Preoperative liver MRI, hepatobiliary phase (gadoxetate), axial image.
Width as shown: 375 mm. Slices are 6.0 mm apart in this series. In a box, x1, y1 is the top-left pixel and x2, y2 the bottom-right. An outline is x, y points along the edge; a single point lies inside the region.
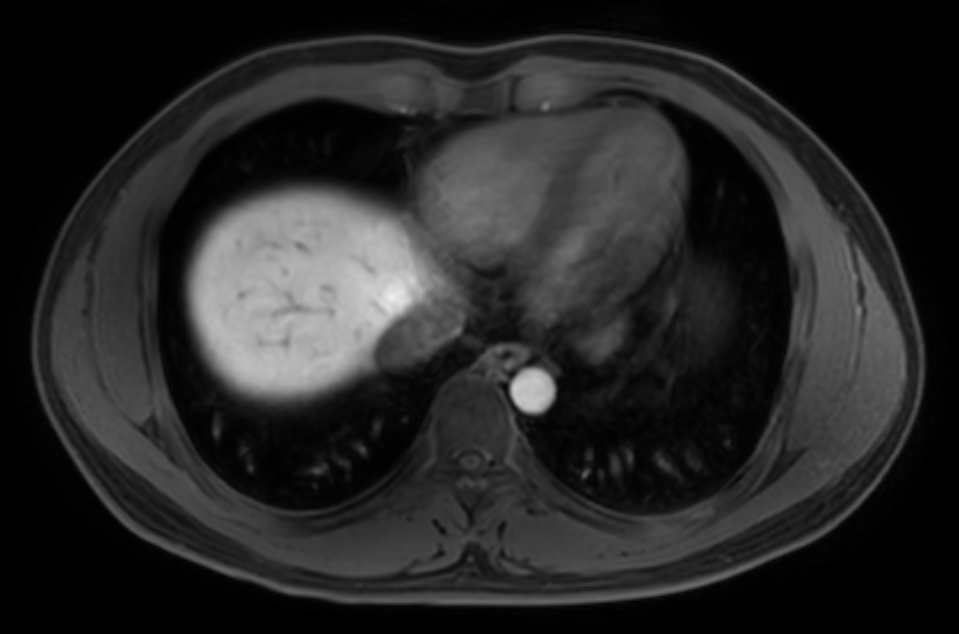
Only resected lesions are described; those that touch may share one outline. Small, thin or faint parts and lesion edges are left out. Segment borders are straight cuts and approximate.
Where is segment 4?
Outline 292,191 346,198 390,221 406,239 415,262 417,289 406,305 393,314 267,202.
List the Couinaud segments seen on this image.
Segments 4, 7 and 8.
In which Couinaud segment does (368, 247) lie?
Segment 4.
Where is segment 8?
Outline 260,200 275,207 392,312 394,316 367,348 225,359 210,353 192,302 196,262 210,232 228,214.
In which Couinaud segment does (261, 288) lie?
Segment 8.